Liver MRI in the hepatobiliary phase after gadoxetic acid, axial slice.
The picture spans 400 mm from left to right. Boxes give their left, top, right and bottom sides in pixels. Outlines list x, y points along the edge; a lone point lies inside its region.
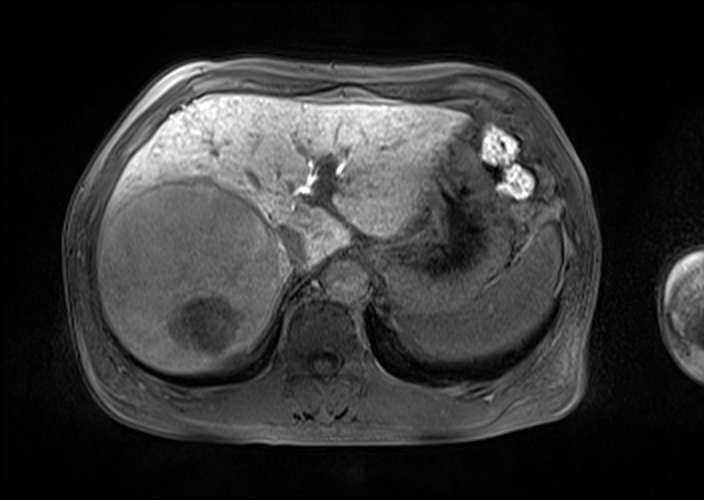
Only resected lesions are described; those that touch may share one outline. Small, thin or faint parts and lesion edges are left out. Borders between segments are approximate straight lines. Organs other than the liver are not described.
Segment I occupies outline (312, 206) (323, 206) (345, 222) (351, 230) (351, 241) (330, 253) (321, 263) (308, 267) (304, 263) (302, 240) (294, 224). Segment II lies at outline (346, 104) (433, 104) (451, 108) (473, 120) (419, 186) (417, 213) (401, 231) (364, 233) (342, 221) (327, 207) (318, 205) (338, 106). Segment IV: outline (220, 96) (337, 106) (319, 203) (308, 207) (293, 225) (282, 221) (206, 107) (204, 100) (207, 102). Segment VII occupies outline (156, 136) (279, 230) (279, 241) (287, 254) (287, 275) (275, 298) (271, 325) (243, 361) (223, 369) (207, 373) (158, 369) (126, 343) (100, 303) (96, 250) (114, 188) (126, 164). Segment VIII occupies outline (194, 102) (205, 104) (281, 218) (283, 225) (279, 229) (232, 197) (227, 189) (156, 135) (156, 130) (174, 112). The liver lesion occupies outline (190, 184) (211, 186) (253, 208) (265, 224) (275, 256) (265, 323) (255, 341) (237, 359) (221, 365) (156, 363) (155, 359) (126, 343) (114, 329) (104, 307) (104, 250) (108, 234) (118, 218) (132, 202) (148, 192), lying in segment VII, 108 mm across on this slice, darker than the surrounding parenchyma.